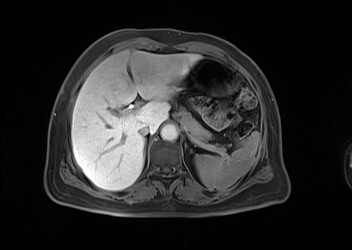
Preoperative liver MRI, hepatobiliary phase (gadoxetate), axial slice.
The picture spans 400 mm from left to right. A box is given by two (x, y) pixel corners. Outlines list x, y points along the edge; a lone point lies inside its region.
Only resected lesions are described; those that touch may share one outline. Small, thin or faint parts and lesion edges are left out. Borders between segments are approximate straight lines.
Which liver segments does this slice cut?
Segments I, III, IV, VII and VIII.
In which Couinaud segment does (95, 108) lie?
Segment VIII.